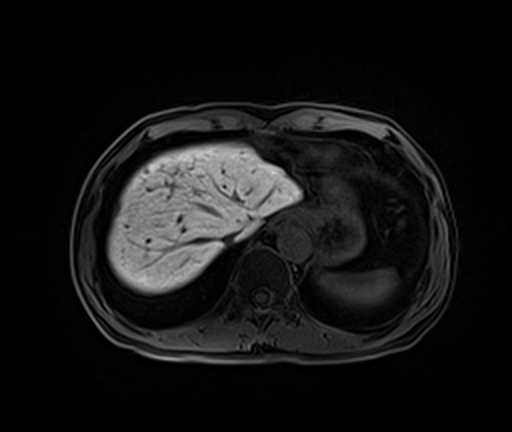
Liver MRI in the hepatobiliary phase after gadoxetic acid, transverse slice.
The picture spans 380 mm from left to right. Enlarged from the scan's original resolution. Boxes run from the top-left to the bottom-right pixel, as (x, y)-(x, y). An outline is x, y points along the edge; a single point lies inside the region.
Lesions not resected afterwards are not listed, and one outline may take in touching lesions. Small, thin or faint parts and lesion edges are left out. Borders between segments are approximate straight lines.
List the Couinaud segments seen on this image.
Segments I, II, IV, VII and VIII.
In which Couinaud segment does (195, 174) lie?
Segment IV (left medial section).
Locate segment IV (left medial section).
Outline (196, 146) (215, 146) (239, 216) (237, 223) (232, 223) (138, 175) (152, 160) (168, 152).
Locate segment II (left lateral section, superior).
Outline (216, 144) (237, 144) (251, 148) (266, 164) (283, 170) (299, 188) (299, 199) (263, 217) (240, 219) (216, 151).
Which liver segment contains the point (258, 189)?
Segment II (left lateral section, superior).
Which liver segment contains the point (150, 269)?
Segment VII (right posterior section, superior).